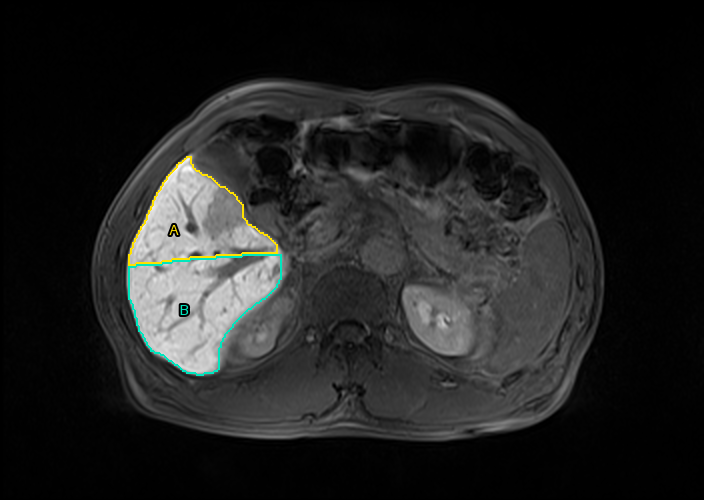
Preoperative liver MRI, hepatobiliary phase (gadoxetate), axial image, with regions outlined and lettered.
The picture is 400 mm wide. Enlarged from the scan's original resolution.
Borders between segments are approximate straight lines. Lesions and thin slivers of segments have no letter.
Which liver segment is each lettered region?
A: Couinaud segment V
B: Couinaud segment VI